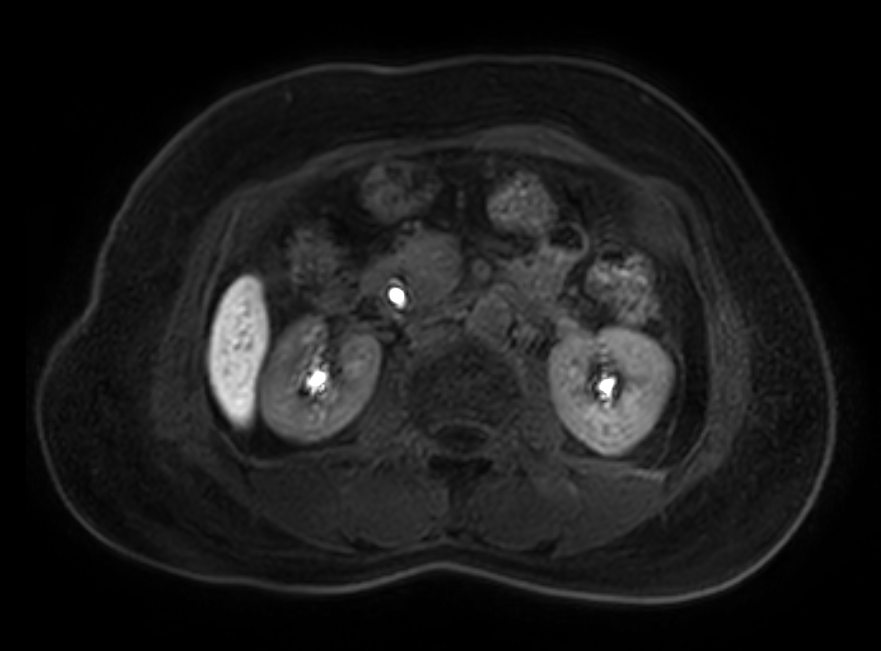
Liver MRI in the hepatobiliary phase after gadoxetic acid, axial slice.
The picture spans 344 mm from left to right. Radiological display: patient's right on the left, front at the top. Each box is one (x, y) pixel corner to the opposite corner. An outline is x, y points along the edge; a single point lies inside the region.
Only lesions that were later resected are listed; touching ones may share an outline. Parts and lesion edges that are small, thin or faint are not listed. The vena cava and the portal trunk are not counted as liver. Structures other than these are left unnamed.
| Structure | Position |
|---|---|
| liver | (210, 276) to (266, 419) |
| right paraspinal muscle group | (250, 454) to (448, 547) |
| left paraspinal muscle group | (473, 458) to (663, 554) |